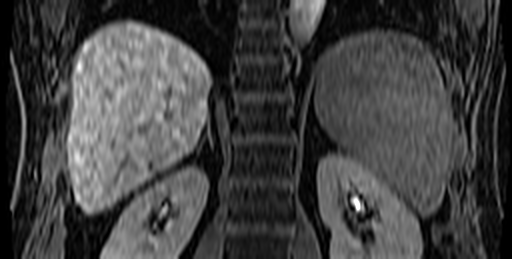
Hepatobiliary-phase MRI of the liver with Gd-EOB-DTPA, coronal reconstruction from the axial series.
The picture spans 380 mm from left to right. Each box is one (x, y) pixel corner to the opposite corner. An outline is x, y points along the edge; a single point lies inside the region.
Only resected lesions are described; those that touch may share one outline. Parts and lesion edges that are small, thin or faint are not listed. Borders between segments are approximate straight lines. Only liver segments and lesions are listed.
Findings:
- Segment VI: outline 74,97 207,97 207,112 199,136 188,153 184,153 166,169 159,169 147,177 135,189 123,193 107,209 99,209 97,213 86,213 76,201 68,160 68,138
- Segment VII: outline 123,20 132,20 134,24 148,24 150,28 168,32 183,45 187,45 203,61 209,74 211,83 207,96 74,96 74,74 78,53 95,32 99,32 107,24 121,24
No lesion that was later resected is cut by this slice.